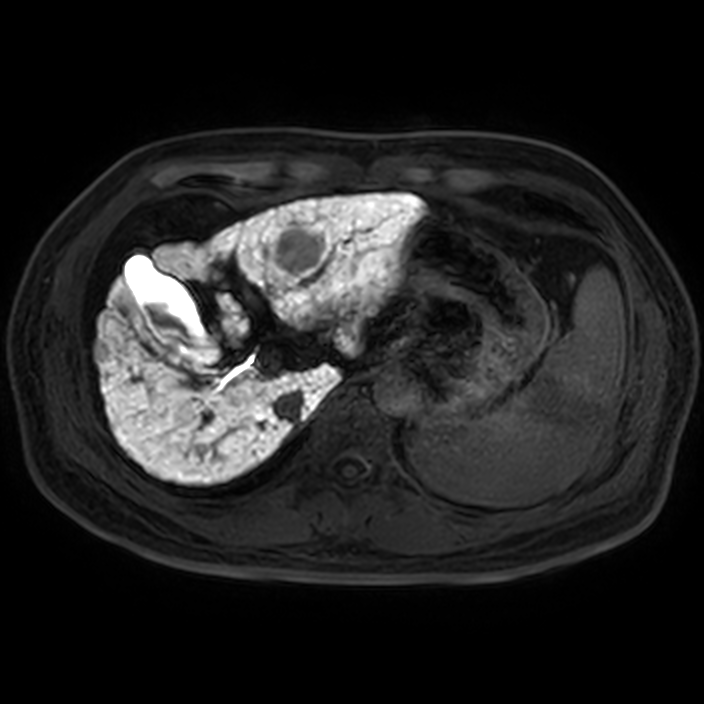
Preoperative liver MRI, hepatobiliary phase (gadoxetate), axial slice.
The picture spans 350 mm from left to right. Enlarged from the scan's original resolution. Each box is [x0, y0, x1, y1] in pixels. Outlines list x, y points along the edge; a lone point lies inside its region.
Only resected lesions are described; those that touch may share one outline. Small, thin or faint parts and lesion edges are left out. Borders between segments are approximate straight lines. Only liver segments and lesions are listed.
Segment 1 lies at outline 320,364 329,364 337,368 339,381 327,392 313,411 304,415 302,396 295,391 278,393 276,380 288,372 301,372. Segment 3 lies at outline 360,194 409,194 417,198 419,213 405,232 393,285 357,320 355,347 346,351 340,341 348,321 343,315 294,321 278,311 272,290 252,281 240,267 232,226 288,204. Segment 4: outline 228,228 231,228 233,236 233,251 225,257 214,259 209,264 209,273 199,283 177,273 160,271 150,259 164,246 203,246 and outline 216,290 227,294 232,300 235,300 245,312 247,329 241,341 226,335 222,331 220,300 218,299. Segment 7 is seen at outline 272,388 277,395 265,411 283,428 283,433 267,455 233,475 219,479 166,477 150,471 126,447 130,442. Segment 8: outline 124,276 145,333 187,366 202,386 227,390 246,382 259,382 275,387 124,445 106,409 98,361 98,322 108,309 112,286. The lesion lies at outline 290,228 325,234 325,247 317,263 299,275 288,275 276,263 278,238, in segment 3, 28 mm across on this slice, hypointense relative to the liver.